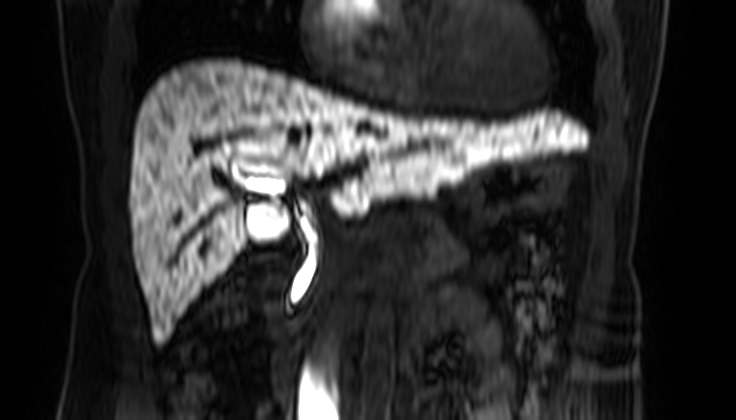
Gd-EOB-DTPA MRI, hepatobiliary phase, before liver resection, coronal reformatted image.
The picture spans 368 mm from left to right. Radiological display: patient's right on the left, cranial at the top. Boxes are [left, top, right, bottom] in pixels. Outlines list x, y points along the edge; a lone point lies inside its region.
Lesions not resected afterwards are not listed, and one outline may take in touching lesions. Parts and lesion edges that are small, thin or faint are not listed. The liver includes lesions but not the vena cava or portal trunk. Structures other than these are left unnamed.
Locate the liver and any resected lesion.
Liver: outline 197,56 250,60 395,120 498,124 556,108 585,129 587,150 493,159 457,171 469,178 434,199 389,195 364,211 337,211 328,197 347,176 362,176 366,159 288,183 225,183 243,221 239,234 257,238 243,241 232,271 191,293 159,347 132,250 136,109 163,76.
No lesion that was later resected is cut by this slice.